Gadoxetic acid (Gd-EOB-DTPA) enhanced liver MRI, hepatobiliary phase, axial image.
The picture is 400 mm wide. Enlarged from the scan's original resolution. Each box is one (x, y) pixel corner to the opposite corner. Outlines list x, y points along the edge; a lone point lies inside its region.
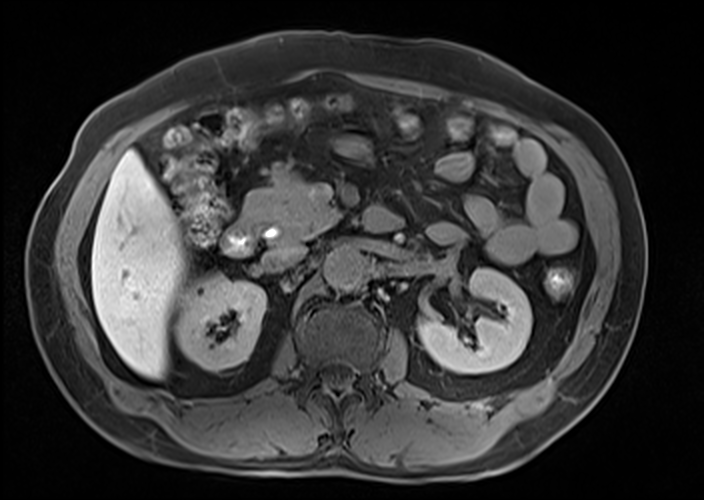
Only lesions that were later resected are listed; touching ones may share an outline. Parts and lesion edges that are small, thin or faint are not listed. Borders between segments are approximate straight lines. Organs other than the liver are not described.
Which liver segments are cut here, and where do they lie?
Couinaud segment V: (92, 148) to (179, 295). Couinaud segment VI is seen at (94, 292) to (171, 379).